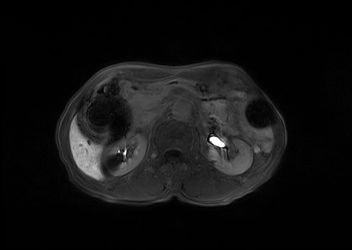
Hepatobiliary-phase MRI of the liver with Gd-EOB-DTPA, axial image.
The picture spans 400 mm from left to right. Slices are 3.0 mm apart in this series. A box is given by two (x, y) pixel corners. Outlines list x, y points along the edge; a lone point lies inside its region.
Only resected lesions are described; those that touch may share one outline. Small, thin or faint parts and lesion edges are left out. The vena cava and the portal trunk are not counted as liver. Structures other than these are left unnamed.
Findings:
- Liver: outline (76, 114) (76, 122) (80, 132) (90, 142) (94, 142) (101, 146) (101, 151) (99, 154) (99, 168) (102, 174) (101, 179) (91, 177) (81, 170) (72, 155) (70, 149) (70, 125)
- Right back muscle group (paraspinal): (141, 186)
- Left back muscle group (paraspinal): (206, 185)